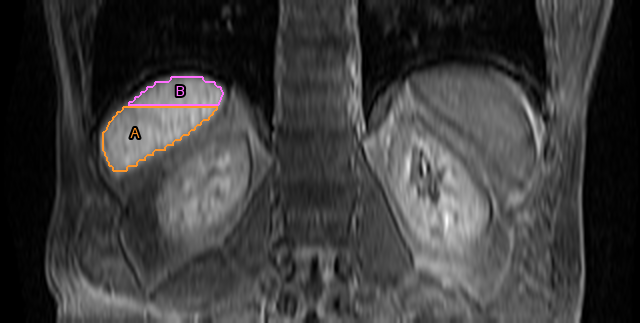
Gadoxetic acid (Gd-EOB-DTPA) enhanced liver MRI, hepatobiliary phase, coronal reconstruction from the axial series, with regions outlined and lettered.
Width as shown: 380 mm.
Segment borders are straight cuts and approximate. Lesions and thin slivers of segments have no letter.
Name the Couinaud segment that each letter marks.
A: segment VI
B: segment VII